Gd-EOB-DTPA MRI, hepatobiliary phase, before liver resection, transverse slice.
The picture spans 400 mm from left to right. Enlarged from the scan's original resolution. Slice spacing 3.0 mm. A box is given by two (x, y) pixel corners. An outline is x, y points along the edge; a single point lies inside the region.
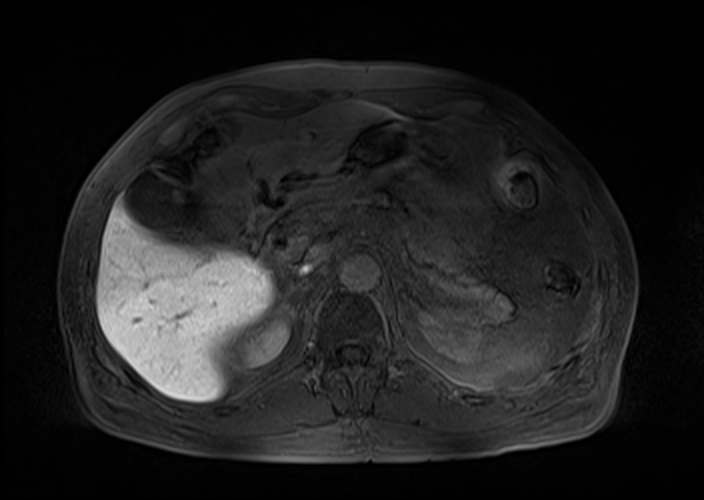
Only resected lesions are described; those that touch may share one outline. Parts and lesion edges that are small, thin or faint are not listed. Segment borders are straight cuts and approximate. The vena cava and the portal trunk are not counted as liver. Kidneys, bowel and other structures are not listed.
{"liver": "outline (118, 202) (136, 226) (158, 240) (173, 242) (194, 252) (239, 254) (267, 272) (271, 288) (267, 305) (223, 346) (227, 385) (219, 399) (192, 401) (160, 391) (106, 335) (100, 315) (100, 262) (104, 234)", "right paraspinal muscle group (erector spinae)": "(279, 409)", "left paraspinal muscle group (erector spinae)": "(416, 404)"}
No lesion that was later resected is cut by this slice.